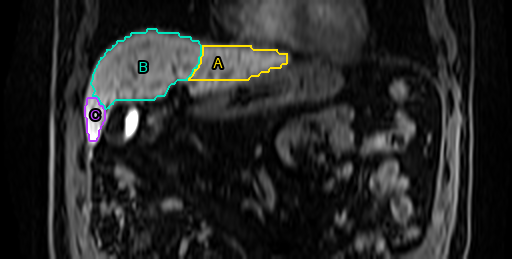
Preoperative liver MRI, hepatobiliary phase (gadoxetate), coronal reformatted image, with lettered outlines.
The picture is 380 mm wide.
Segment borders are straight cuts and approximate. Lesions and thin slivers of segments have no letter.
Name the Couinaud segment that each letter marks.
A: segment II
B: segment IV
C: segment V